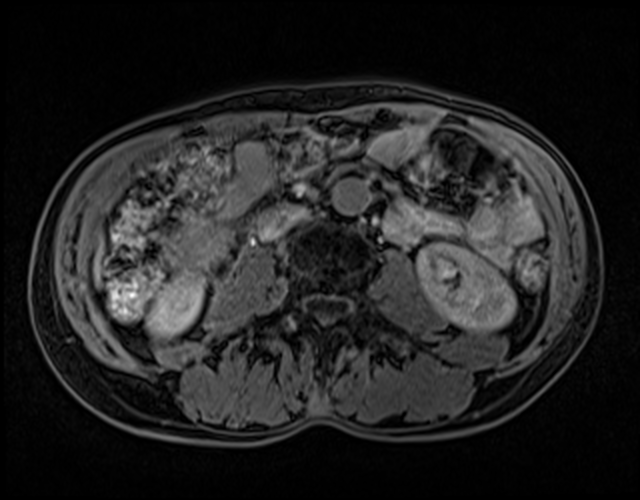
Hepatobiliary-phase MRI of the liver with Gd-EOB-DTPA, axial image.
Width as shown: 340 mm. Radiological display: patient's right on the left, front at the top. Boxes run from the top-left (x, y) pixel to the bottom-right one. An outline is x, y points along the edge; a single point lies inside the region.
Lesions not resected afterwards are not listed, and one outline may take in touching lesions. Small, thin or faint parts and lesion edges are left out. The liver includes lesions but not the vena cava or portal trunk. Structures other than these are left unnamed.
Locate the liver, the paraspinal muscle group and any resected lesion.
The liver is seen at (101, 248). The right paraspinal muscle group is seen at outline 282,348 295,350 294,368 311,350 315,379 309,397 297,400 299,413 226,427 182,403 184,368 215,374 224,364 243,364 248,372 271,368 275,380. The left paraspinal muscle group lies at outline 360,346 371,354 372,378 378,370 401,374 420,358 443,360 471,374 473,393 457,413 440,409 421,419 408,419 403,411 373,421 359,411 340,413 332,387 336,356.
No resected lesion lies on this slice.